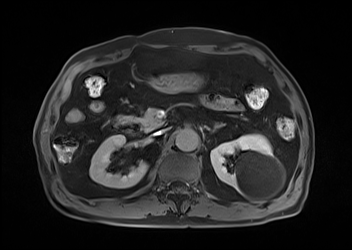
Gadoxetic acid (Gd-EOB-DTPA) enhanced liver MRI, hepatobiliary phase, axial image.
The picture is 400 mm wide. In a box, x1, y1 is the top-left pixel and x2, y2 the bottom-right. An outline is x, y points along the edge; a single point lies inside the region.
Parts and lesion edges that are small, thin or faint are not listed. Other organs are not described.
{"right paraspinal musculature": "x1=97 y1=197 x2=176 y2=218", "left paraspinal musculature": "x1=181 y1=199 x2=264 y2=219"}